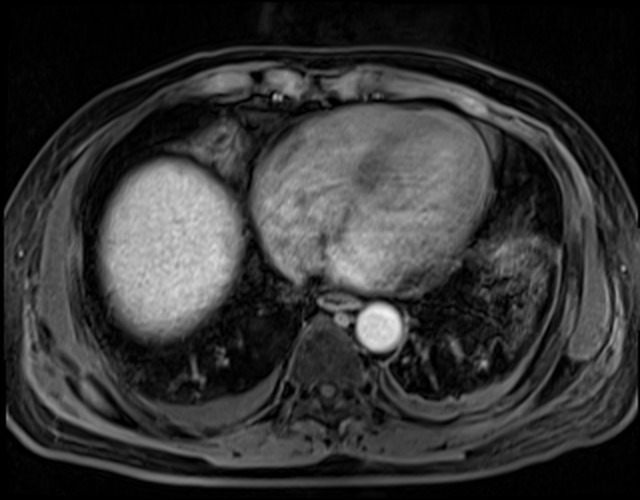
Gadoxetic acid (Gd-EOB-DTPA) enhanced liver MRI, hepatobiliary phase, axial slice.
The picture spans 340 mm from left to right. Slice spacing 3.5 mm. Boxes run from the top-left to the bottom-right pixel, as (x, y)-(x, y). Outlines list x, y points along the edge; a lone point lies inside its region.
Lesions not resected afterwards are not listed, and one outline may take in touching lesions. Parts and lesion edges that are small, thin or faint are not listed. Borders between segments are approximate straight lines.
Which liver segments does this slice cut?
S4, S7 and S8.
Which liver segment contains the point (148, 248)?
S8.